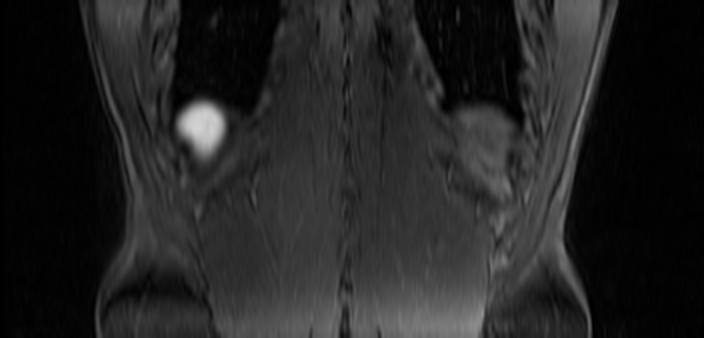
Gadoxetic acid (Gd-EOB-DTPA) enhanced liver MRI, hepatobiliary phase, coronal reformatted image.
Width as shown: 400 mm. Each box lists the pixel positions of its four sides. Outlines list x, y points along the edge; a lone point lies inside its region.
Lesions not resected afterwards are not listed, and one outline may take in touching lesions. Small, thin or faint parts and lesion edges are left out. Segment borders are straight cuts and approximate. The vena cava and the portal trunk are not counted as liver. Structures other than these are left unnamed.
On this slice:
- Liver: outline (193, 106) (208, 106) (211, 111) (219, 112) (218, 121) (225, 122) (221, 141) (216, 142) (210, 152) (195, 152) (196, 143) (184, 135) (182, 122) (176, 120) (177, 116) (188, 116)
No lesion that was later resected is cut by this slice.